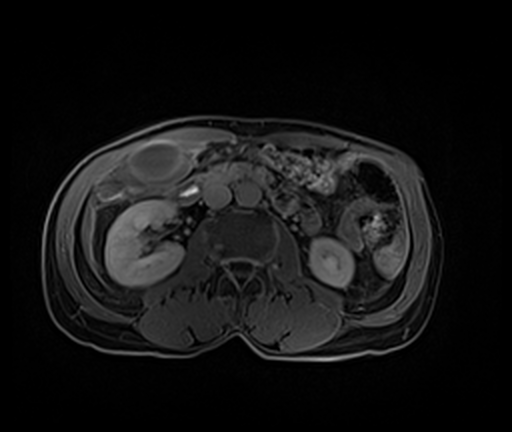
Hepatobiliary-phase MRI of the liver with Gd-EOB-DTPA, axial image.
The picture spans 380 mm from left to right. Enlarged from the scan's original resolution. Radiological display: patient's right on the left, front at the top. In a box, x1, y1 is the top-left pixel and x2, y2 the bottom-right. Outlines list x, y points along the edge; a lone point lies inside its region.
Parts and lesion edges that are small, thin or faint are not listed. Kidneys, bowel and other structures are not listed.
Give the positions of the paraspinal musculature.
Right paraspinal musculature: x1=140 y1=290 x2=233 y2=347. Left paraspinal musculature: x1=246 y1=296 x2=339 y2=353.